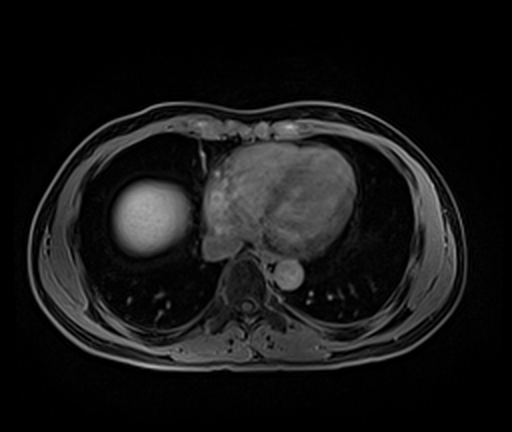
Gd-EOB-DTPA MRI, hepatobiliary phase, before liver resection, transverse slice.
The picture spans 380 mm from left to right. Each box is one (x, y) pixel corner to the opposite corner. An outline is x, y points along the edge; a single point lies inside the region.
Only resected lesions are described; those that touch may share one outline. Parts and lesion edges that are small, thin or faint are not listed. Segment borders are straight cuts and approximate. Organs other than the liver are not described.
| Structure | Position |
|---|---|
| S4 | outline 146,184 159,184 160,186 169,186 170,188 177,190 181,194 183,203 185,204 185,215 182,217 171,207 168,207 159,197 156,197 147,187 144,187 |
| S8 | outline 136,186 147,188 183,218 181,231 161,247 140,251 128,247 118,237 118,204 124,194 |
No lesion that was later resected is cut by this slice.